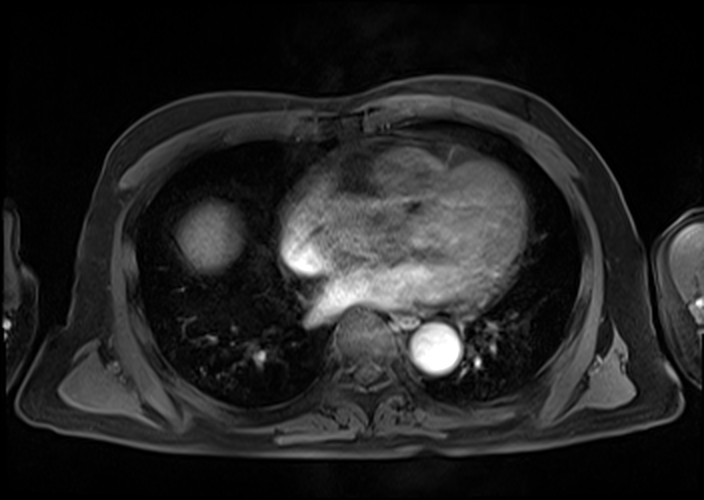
Liver MRI in the hepatobiliary phase after gadoxetic acid, axial slice.
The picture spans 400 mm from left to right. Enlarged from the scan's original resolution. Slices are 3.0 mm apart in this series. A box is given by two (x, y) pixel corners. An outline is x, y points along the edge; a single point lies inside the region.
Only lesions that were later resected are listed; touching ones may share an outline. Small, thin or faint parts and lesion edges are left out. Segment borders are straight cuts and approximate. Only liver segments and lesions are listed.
S4 is seen at outline (196, 218) (215, 220) (225, 224) (233, 234) (233, 241) (220, 241) (219, 239) (208, 239) (207, 237) (196, 237) (195, 235) (180, 233) (188, 222). S8: outline (178, 234) (207, 238) (208, 240) (219, 240) (220, 242) (235, 242) (233, 253) (227, 261) (213, 267) (196, 265) (182, 249) (178, 241).
No resected lesion lies on this slice.